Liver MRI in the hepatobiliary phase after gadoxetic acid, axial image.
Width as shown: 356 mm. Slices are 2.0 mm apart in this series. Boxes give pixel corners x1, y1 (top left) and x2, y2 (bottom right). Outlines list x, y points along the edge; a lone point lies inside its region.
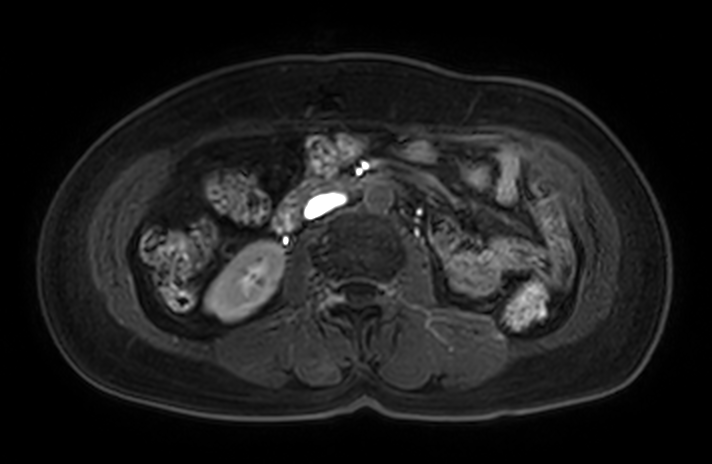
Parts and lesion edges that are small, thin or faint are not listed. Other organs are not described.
The right paraspinal muscle group is seen at x1=218 y1=326 x2=357 y2=387. The left paraspinal muscle group lies at x1=378 y1=316 x2=509 y2=387.